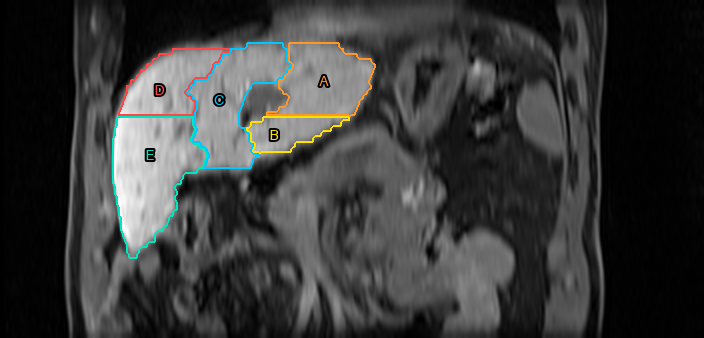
Gadoxetic acid (Gd-EOB-DTPA) enhanced liver MRI, hepatobiliary phase, coronal reformat, with lettered outlines.
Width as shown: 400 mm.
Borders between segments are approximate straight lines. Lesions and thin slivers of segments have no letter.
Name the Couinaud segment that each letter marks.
A: segment II
B: segment III
C: segment IV
D: segment VIII
E: segment V